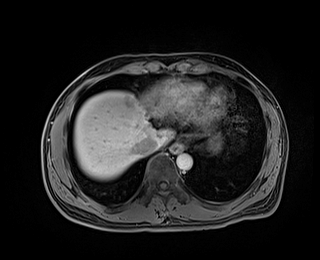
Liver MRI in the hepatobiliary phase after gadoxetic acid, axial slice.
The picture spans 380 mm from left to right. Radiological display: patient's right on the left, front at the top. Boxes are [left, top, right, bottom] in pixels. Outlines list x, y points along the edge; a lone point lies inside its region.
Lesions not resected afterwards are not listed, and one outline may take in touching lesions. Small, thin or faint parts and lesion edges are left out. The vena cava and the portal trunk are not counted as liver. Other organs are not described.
On this slice:
- Liver: outline 110,90 118,90 132,94 136,103 142,110 146,120 150,124 150,127 155,129 155,134 147,136 132,147 140,156 118,176 109,180 99,180 85,173 79,165 74,149 74,125 77,113 87,99 100,92 and point (163, 136)
- Lesion: outline 126,95 131,96 131,97 136,101 136,104 132,109 130,109 126,106 126,103 124,101 124,97; longest diameter 19 mm here